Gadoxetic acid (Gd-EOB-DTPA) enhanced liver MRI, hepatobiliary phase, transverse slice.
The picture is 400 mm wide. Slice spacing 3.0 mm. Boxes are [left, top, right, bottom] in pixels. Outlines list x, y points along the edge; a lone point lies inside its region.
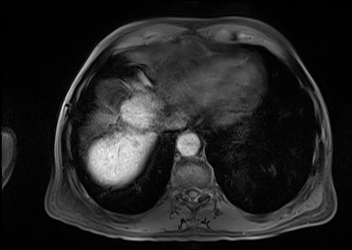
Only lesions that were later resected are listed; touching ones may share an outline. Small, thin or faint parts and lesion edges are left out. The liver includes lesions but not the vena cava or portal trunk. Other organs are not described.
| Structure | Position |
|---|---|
| liver | outline 137,95 150,96 156,104 153,110 153,115 150,118 147,127 147,132 152,136 152,140 138,168 128,179 115,183 101,181 94,175 89,167 90,150 98,141 107,138 120,128 123,123 121,115 122,105 |